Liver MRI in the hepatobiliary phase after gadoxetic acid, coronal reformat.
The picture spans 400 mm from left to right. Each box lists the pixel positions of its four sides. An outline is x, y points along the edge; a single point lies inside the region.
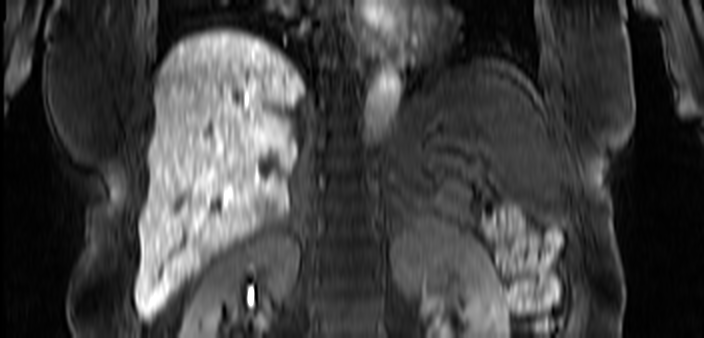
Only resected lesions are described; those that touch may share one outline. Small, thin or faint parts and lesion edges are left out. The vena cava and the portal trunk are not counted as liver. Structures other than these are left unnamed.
Liver: left=134, top=26, right=305, bottom=321. Spleen: left=474, top=79, right=557, bottom=200. The hepatic lesion lies at left=256, top=195, right=277, bottom=216, 15 mm across on this slice, darker than the surrounding parenchyma.